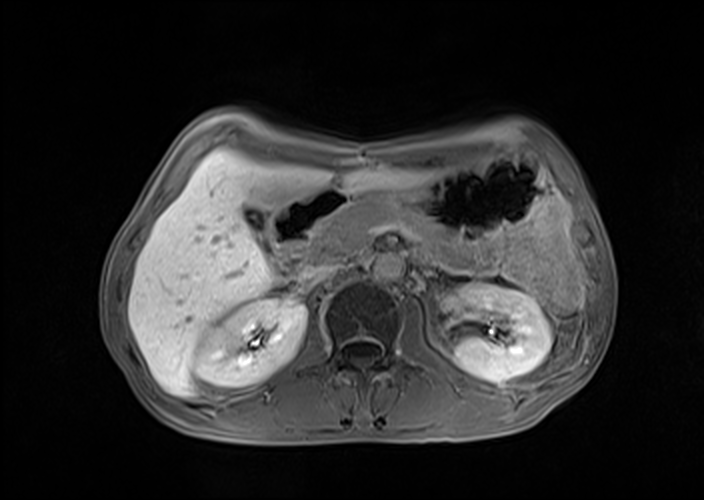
Gadoxetic acid (Gd-EOB-DTPA) enhanced liver MRI, hepatobiliary phase, axial slice.
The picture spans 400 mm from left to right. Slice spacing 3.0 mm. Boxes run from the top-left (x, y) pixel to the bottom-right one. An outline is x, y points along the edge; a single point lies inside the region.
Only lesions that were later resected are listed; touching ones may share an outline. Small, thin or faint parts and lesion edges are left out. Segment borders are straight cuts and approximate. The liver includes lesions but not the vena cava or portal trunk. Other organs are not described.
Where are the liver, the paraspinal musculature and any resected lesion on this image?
The liver occupies outline 220,148 231,148 264,164 331,170 331,181 319,191 299,201 282,203 275,209 239,206 241,221 247,226 247,233 269,270 269,285 228,307 203,328 195,340 191,366 195,397 178,397 162,389 132,333 132,324 128,321 130,288 138,258 158,218 176,201 196,166 and box (340, 170) to (437, 195). Right paraspinal musculature: (303, 403). Left paraspinal musculature: (426, 400).